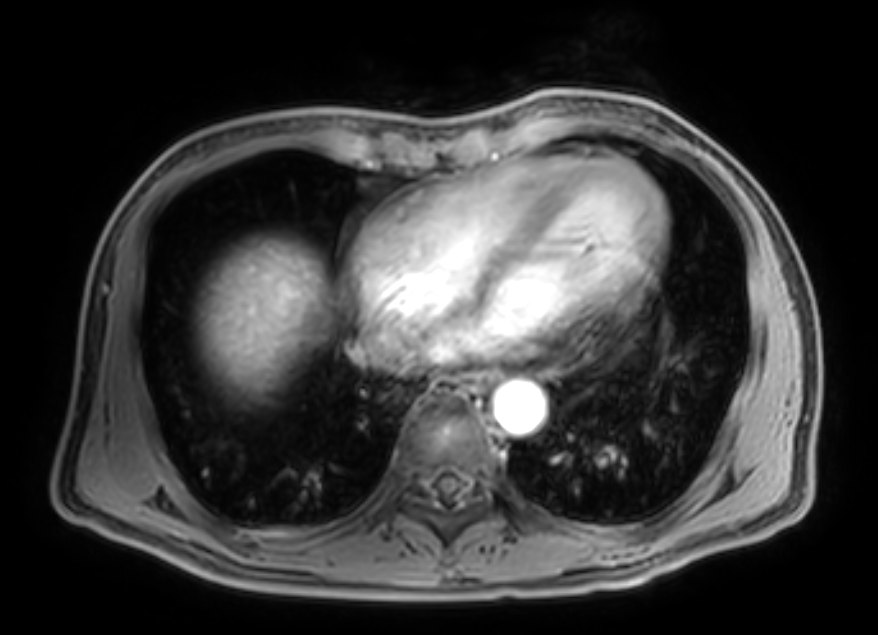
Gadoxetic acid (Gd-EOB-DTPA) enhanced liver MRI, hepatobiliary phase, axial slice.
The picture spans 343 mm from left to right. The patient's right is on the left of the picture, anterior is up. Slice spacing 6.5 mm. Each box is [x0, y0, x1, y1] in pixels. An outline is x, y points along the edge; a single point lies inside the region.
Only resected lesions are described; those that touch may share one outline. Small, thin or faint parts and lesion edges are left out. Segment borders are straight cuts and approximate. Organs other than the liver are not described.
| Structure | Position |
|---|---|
| segment VII | (244, 370) |
| segment VIII | (264, 294) |